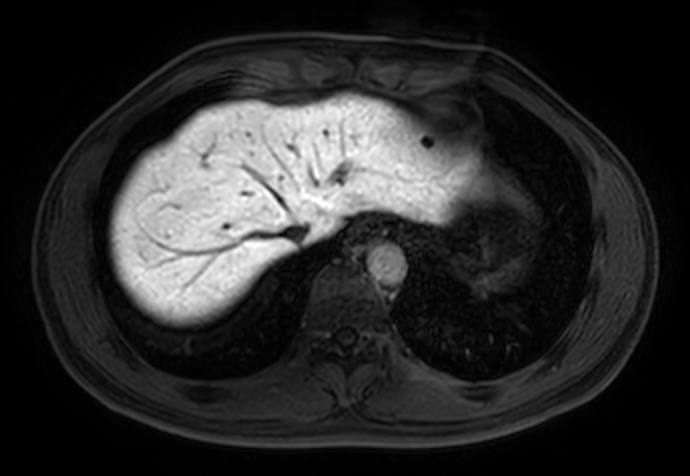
Gadoxetic acid (Gd-EOB-DTPA) enhanced liver MRI, hepatobiliary phase, axial slice.
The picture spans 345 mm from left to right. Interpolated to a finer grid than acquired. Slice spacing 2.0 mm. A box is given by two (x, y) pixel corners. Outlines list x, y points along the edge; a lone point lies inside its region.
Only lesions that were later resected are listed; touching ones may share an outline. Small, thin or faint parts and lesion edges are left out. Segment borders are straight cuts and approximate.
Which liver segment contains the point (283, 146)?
Segment IV.
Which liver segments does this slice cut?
Segments I, II, IV, VII and VIII.
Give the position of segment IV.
Outline (234, 102) (263, 102) (282, 108) (321, 104) (319, 209) (301, 217) (296, 215) (225, 145) (192, 121) (204, 110).
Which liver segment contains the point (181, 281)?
Segment VII.
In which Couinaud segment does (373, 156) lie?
Segment II.